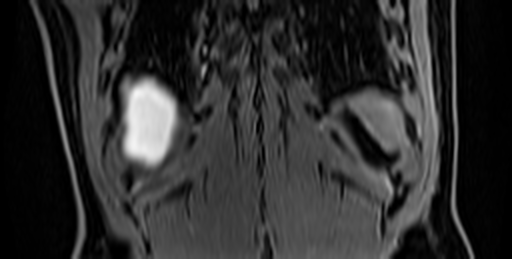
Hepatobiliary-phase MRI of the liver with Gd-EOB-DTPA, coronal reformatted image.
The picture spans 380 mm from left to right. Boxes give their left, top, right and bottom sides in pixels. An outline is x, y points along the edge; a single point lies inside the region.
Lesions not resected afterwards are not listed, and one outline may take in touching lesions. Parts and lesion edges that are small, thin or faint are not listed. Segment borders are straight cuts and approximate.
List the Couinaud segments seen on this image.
Couinaud segment VI.
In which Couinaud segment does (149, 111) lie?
Couinaud segment VI.